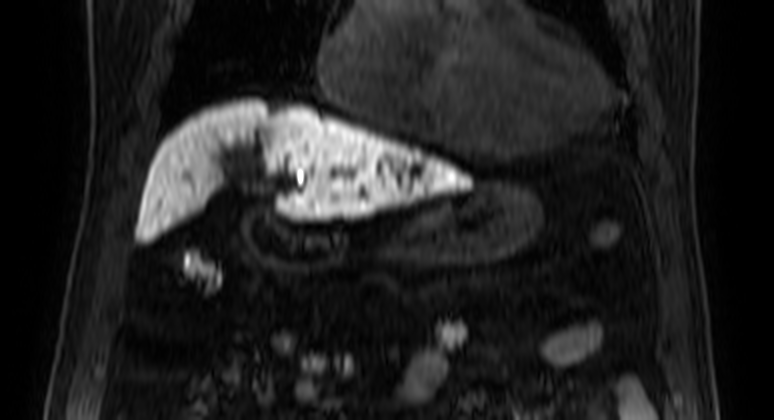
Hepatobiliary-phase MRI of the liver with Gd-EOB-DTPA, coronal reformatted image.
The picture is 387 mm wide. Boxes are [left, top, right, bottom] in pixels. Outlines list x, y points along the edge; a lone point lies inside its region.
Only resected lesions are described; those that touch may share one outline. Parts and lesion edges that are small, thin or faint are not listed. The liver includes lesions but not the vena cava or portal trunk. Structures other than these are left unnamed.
{"liver": "outline 229,96 338,112 351,124 370,124 418,144 454,164 469,182 462,191 383,203 352,219 291,219 276,201 281,192 300,188 308,171 227,171 227,186 213,191 194,219 137,243 150,177 174,129", "hepatic lesion": "outline 399,148 421,149 417,153 419,158 428,160 435,169 433,173 435,178 431,181 430,191 376,190 377,184 388,182 384,169 390,165 385,163 382,157 400,156 402,153 398,150; measuring 31 mm on this slice"}